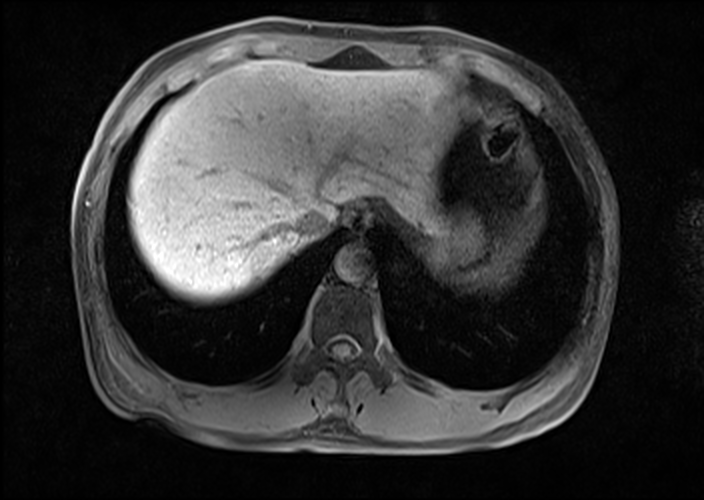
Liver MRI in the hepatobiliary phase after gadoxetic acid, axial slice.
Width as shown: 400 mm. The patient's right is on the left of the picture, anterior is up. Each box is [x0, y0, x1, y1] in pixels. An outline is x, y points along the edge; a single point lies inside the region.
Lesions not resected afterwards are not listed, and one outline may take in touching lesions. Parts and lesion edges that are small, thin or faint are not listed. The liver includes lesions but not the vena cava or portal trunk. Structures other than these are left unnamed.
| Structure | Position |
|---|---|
| liver | [130, 60, 455, 297] |
This slice passes through no resected lesion.